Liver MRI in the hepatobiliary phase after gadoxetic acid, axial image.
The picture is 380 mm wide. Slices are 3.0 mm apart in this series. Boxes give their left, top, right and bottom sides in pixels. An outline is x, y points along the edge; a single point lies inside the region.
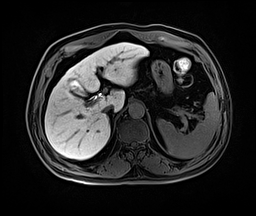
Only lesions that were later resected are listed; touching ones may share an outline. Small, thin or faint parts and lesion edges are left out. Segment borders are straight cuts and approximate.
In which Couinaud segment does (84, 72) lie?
Segment IV.
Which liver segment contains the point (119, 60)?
Segment III.
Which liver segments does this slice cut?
Segments I, III, IV, VII and VIII.
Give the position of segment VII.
Outline (103, 113) (106, 115) (106, 118) (109, 124) (109, 135) (101, 149) (94, 153) (90, 158) (73, 159) (60, 153) (51, 145) (45, 131) (45, 126).